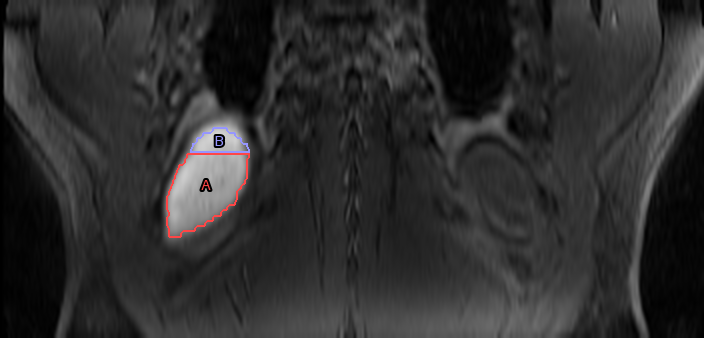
Gd-EOB-DTPA MRI, hepatobiliary phase, before liver resection, coronal reformatted image, with regions outlined and lettered.
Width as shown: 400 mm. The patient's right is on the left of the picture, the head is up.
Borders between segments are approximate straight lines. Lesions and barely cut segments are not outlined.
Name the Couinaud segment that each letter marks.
A: Couinaud segment VI
B: Couinaud segment VII